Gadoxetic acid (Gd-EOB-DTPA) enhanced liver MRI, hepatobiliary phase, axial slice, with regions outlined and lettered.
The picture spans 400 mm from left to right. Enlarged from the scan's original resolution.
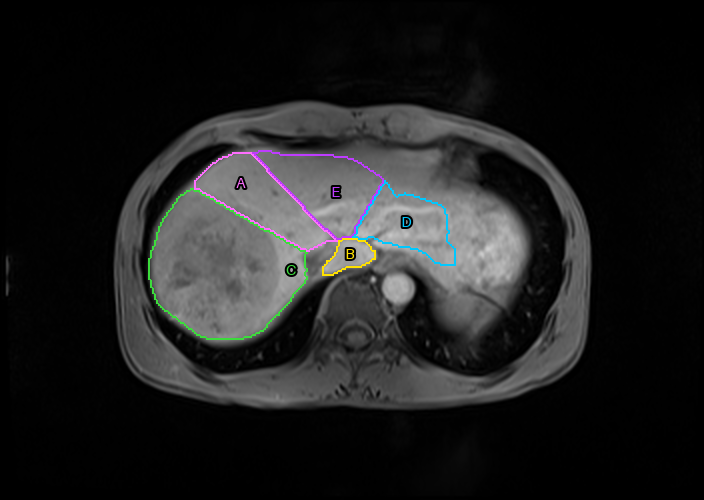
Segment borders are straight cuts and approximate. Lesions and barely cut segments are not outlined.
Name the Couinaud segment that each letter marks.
A: segment VIII
B: segment I
C: segment VII
D: segment II
E: segment IV